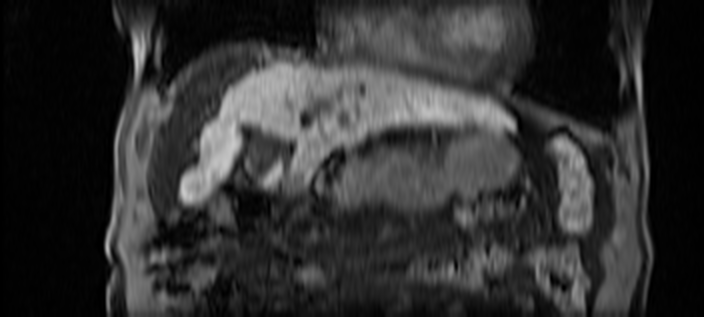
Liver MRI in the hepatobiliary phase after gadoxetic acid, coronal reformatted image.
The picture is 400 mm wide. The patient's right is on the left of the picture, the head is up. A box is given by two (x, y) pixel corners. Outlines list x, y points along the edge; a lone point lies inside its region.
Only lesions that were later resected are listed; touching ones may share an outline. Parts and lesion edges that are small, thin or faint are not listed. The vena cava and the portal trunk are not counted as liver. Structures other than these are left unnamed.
{"liver": "outline (271, 63) (315, 69) (370, 63) (463, 85) (494, 100) (515, 125) (379, 126) (358, 142) (333, 147) (305, 194) (286, 188) (296, 138) (237, 126) (239, 146) (223, 178) (202, 200) (185, 200) (180, 186) (200, 162) (204, 128) (218, 120) (234, 85)"}
No lesion that was later resected is cut by this slice.